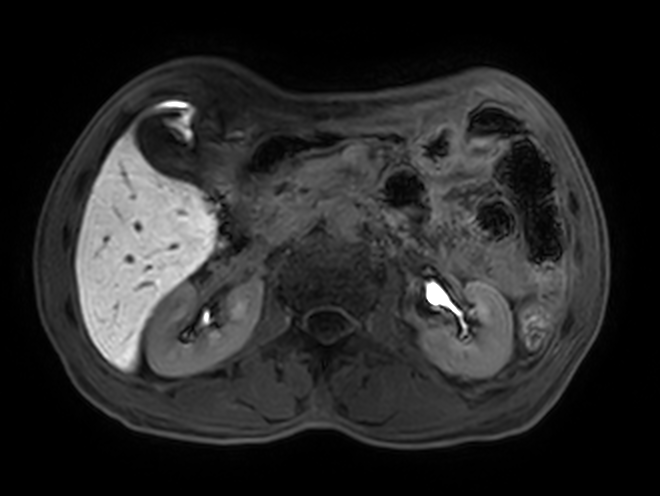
Hepatobiliary-phase MRI of the liver with Gd-EOB-DTPA, axial image.
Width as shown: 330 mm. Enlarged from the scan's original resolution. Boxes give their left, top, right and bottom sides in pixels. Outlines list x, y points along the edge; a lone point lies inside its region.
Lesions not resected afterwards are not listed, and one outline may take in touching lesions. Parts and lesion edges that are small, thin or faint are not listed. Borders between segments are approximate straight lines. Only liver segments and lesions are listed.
Located structures:
- S5: outline (124, 136) (131, 136) (143, 159) (158, 174) (189, 184) (199, 192) (215, 222) (211, 249) (205, 257) (76, 261) (80, 230) (94, 184) (108, 154)
- S6: outline (180, 258) (205, 259) (155, 302) (139, 330) (131, 365) (120, 367) (112, 363) (88, 333) (80, 307) (76, 262)
No lesion that was later resected is cut by this slice.